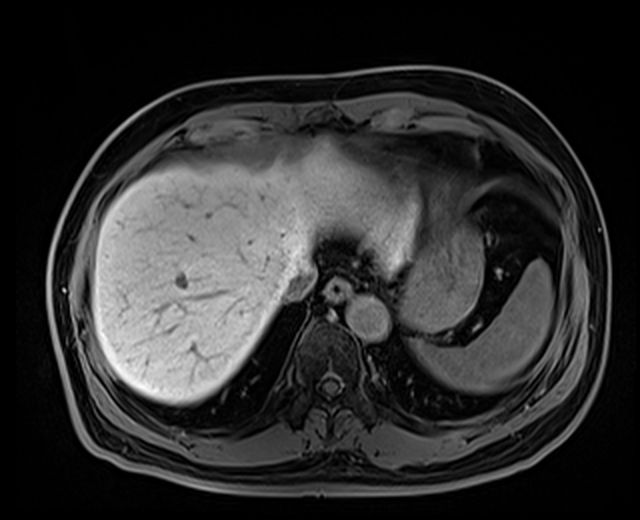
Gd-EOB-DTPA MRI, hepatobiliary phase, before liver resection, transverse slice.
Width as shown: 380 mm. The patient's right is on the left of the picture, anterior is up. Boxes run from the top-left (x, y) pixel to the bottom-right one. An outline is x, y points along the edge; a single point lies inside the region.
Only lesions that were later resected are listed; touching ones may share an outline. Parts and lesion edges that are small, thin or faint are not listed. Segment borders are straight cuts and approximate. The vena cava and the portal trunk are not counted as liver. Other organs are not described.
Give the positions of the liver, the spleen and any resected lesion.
The liver is seen at (94, 142) to (417, 403). Spleen: outline 538,260 549,268 551,317 547,322 547,335 517,369 502,375 495,385 468,389 444,381 410,347 408,338 413,336 426,344 439,346 440,350 465,350 488,329 524,272.